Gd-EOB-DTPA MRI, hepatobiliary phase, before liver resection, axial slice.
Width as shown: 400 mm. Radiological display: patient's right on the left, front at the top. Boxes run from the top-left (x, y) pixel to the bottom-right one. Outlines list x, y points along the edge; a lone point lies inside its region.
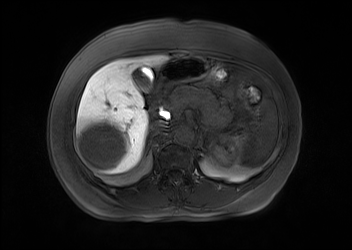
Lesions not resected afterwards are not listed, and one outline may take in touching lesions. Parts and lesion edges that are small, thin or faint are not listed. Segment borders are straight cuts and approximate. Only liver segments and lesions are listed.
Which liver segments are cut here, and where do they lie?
Segment 4 lies at outline 151,55 167,55 169,59 163,64 161,64 157,68 152,68 149,66 140,66 134,70 133,69 129,61 130,59 136,59 139,57 145,57. Segment 5 lies at outline 118,60 128,60 133,70 130,73 130,81 143,101 141,109 145,113 144,126 79,104 80,97 89,78 103,66. Segment 6 lies at outline 78,104 145,128 140,155 137,162 132,167 120,172 106,173 92,168 85,162 78,150 76,140. The focal liver lesion is seen at outline 102,121 112,124 120,132 125,142 124,152 119,161 109,169 98,169 90,165 82,156 78,143 78,137 86,126, located in segment 6, longest diameter 57 mm here, hypointense relative to the liver.